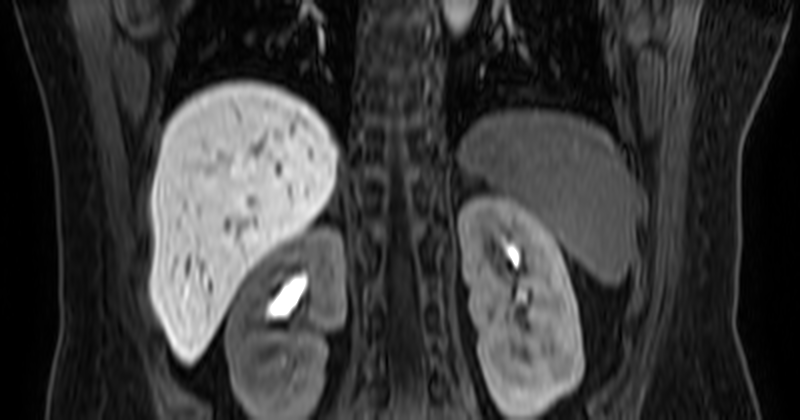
Gd-EOB-DTPA MRI, hepatobiliary phase, before liver resection, coronal reformatted image.
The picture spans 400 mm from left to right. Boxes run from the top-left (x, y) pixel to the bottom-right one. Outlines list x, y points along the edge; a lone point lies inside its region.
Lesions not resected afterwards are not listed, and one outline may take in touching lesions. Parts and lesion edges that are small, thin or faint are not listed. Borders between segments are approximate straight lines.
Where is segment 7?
(158, 84) to (337, 167).
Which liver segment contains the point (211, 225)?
Segment 6.
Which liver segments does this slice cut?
Segments 6 and 7.
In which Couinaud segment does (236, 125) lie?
Segment 7.